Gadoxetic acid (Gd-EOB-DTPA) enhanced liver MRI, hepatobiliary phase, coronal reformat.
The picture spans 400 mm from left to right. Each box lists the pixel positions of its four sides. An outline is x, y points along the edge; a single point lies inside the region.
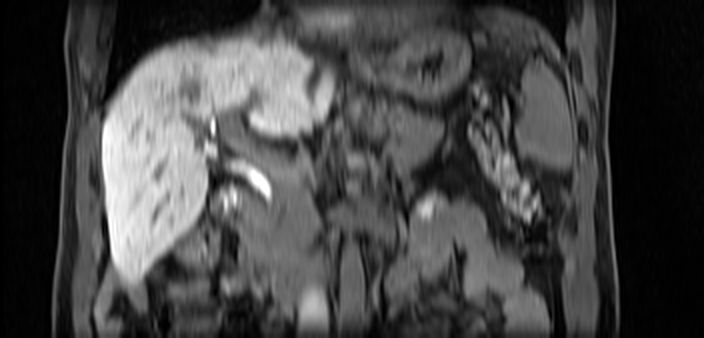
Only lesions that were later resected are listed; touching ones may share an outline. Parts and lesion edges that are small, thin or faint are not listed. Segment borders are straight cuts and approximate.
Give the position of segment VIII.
Outline (207, 37) (271, 37) (263, 43) (271, 56) (259, 64) (257, 77) (249, 80) (245, 91) (253, 95) (255, 105) (240, 115) (108, 115) (122, 80) (130, 77) (147, 53) (174, 48) (177, 42) (204, 42).
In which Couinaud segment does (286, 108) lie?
Segment I.
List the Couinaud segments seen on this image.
Segments I, II, IV, V and VIII.
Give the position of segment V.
Outline (105, 116) (221, 117) (217, 122) (220, 131) (199, 133) (201, 146) (209, 149) (205, 159) (209, 183) (197, 220) (181, 233) (169, 252) (155, 260) (142, 279) (132, 284) (124, 283) (110, 257) (102, 172).
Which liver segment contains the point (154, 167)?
Segment V.
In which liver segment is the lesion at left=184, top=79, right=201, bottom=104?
Segment VIII.
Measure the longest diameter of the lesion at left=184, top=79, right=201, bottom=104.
About 14 mm.
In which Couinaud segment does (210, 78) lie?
Segment VIII.